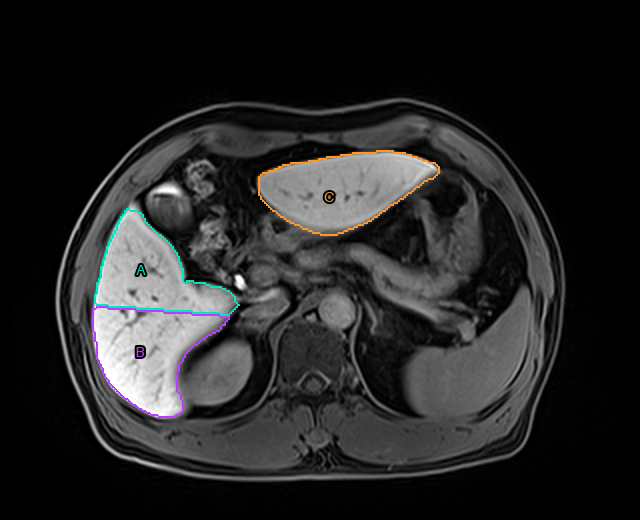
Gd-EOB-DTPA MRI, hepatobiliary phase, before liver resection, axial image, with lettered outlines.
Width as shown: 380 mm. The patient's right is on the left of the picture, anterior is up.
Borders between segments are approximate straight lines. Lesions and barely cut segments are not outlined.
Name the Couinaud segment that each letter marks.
A: segment V (right anterior section, inferior)
B: segment VI (right posterior section, inferior)
C: segment III (left lateral section, inferior)